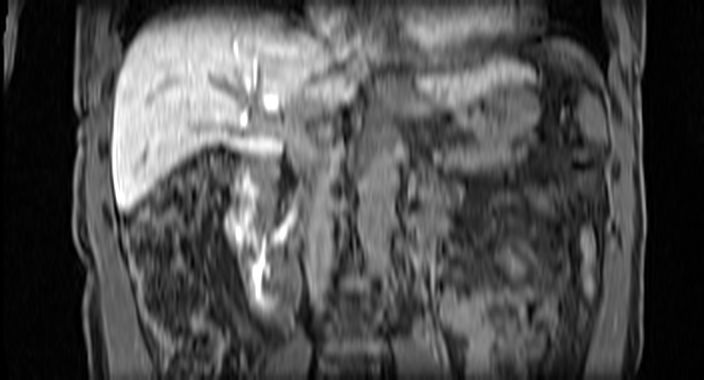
Gadoxetic acid (Gd-EOB-DTPA) enhanced liver MRI, hepatobiliary phase, coronal reformatted image.
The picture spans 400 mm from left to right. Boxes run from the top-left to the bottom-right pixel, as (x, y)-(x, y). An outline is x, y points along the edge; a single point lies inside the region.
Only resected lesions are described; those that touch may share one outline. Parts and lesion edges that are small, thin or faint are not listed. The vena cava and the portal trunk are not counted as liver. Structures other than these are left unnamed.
Liver: box (110, 5)-(359, 210) and outline (505, 58) (516, 58) (525, 69) (535, 69) (533, 77) (523, 78) (506, 94) (483, 94) (478, 105) (450, 105) (448, 110) (443, 110) (436, 99) (429, 99) (416, 88) (419, 74) (464, 74) (466, 69) (488, 69) (491, 63) (502, 63). The spleen occupies (580, 100)-(603, 136).